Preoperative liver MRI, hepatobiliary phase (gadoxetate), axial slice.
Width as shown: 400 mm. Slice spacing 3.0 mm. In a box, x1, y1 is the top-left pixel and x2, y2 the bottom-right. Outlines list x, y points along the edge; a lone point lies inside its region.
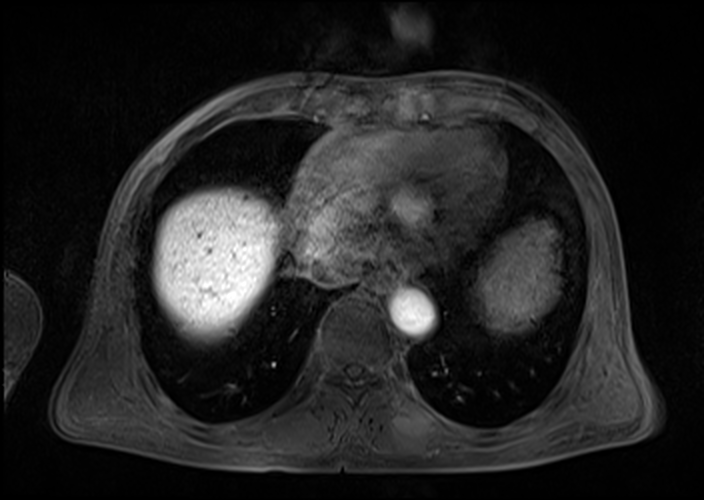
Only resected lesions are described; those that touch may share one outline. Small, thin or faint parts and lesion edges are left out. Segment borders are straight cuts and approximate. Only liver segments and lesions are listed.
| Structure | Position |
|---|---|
| Couinaud segment IV | outline 218,192 229,192 247,198 267,212 273,225 |
| Couinaud segment VII | outline 266,274 269,274 269,283 265,291 239,327 225,337 205,341 192,339 174,323 160,299 160,294 168,292 |
| Couinaud segment VIII | outline 200,192 217,192 275,228 277,241 271,269 265,275 158,295 154,285 154,246 162,218 176,200 |
No lesion that was later resected is cut by this slice.